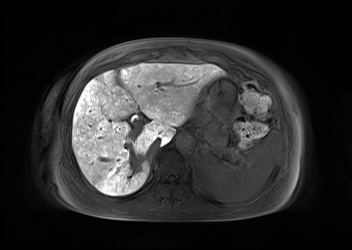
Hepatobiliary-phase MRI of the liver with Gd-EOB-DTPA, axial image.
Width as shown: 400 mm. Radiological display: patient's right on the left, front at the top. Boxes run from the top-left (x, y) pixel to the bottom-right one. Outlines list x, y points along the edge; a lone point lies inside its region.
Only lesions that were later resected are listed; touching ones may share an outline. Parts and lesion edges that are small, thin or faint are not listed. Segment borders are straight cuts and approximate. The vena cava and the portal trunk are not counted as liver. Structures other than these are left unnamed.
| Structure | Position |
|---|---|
| liver | (72, 62) to (228, 196) |
| spleen | outline 273,130 279,133 280,144 268,177 258,190 244,199 225,198 211,182 210,168 222,166 233,172 243,170 248,166 251,152 259,146 |